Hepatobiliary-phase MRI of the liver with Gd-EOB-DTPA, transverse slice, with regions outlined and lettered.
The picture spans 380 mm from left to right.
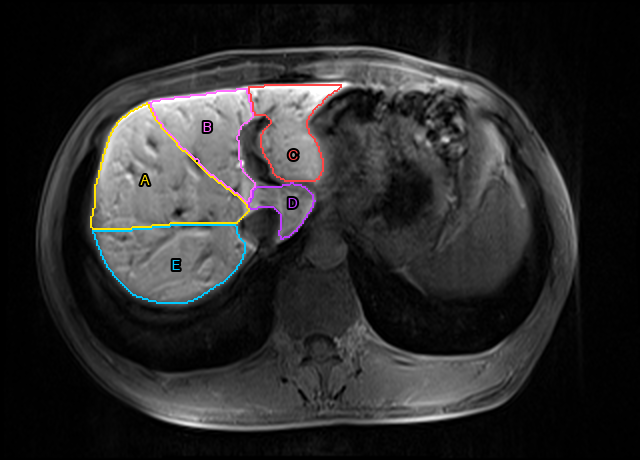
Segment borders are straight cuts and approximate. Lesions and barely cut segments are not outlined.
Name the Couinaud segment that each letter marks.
A: Couinaud segment VIII
B: Couinaud segment IV
C: Couinaud segment III
D: Couinaud segment I
E: Couinaud segment VII